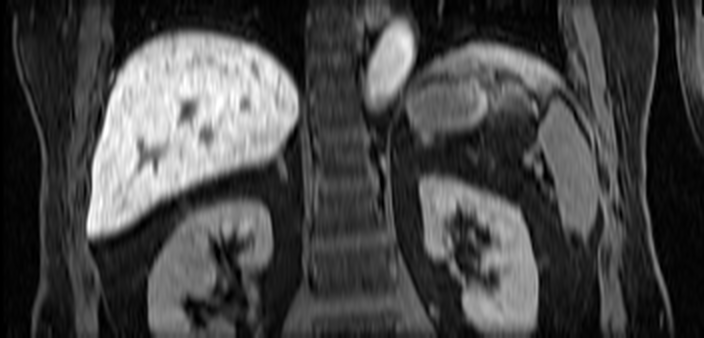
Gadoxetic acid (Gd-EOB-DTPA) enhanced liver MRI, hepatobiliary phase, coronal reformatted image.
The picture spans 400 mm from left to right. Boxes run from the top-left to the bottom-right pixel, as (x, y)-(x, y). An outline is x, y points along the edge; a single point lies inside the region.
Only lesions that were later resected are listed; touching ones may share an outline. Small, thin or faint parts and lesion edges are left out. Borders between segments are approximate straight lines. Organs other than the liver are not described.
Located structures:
- S6: outline (105, 116) (297, 116) (297, 120) (289, 128) (281, 151) (268, 163) (221, 173) (208, 184) (171, 194) (152, 210) (145, 210) (124, 231) (113, 231) (110, 237) (89, 237) (90, 170)
- S7: outline (191, 26) (200, 26) (203, 32) (230, 32) (233, 37) (254, 42) (263, 53) (270, 53) (293, 80) (299, 107) (297, 115) (106, 115) (110, 95) (128, 93) (126, 89) (112, 88) (117, 74) (190, 72)
- S8: outline (175, 26) (189, 27) (188, 73) (118, 73) (124, 59) (134, 56) (134, 48) (140, 48) (143, 42) (156, 37) (159, 32) (172, 32)